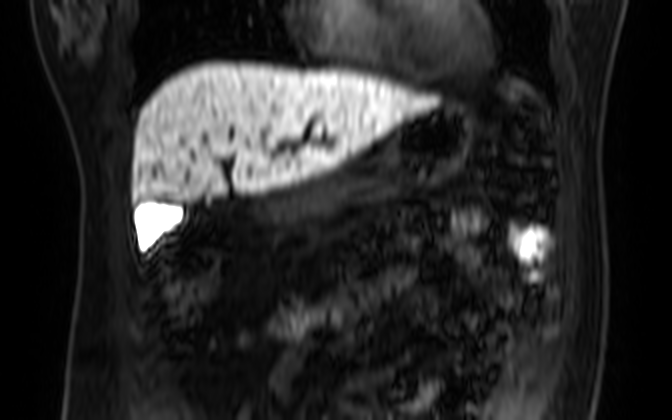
Gd-EOB-DTPA MRI, hepatobiliary phase, before liver resection, coronal reformat.
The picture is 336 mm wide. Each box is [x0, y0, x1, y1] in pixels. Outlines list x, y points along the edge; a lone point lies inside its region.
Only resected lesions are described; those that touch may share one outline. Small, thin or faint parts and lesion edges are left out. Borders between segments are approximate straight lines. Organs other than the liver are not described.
Anatomy and findings:
- Segment II: outline 323,68 348,68 351,72 382,76 413,92 434,92 441,102 424,115 411,115 392,131 274,131 288,114 290,101 296,98 294,72 320,72
- Segment III: outline 267,132 385,134 376,143 363,147 358,155 349,155 328,171 319,171 294,183 283,183 280,187 267,187 264,191 237,191 232,182 236,160
- Segment IV: outline 201,64 284,68 293,72 295,98 278,127 267,131 244,155 223,161 224,191 205,191 196,203 157,195 135,207 130,197 142,109 169,80